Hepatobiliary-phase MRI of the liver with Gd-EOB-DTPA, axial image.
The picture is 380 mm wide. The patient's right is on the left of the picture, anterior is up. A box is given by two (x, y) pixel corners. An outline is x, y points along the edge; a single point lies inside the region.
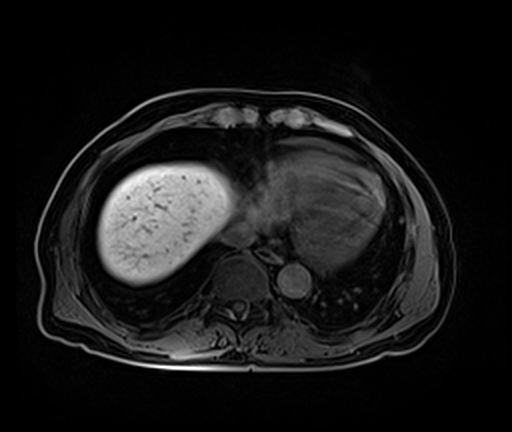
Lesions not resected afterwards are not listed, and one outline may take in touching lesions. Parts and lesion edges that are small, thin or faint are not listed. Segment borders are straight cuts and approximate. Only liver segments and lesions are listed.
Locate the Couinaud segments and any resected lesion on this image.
Segment II is seen at outline (206, 168) (217, 174) (227, 184) (231, 194) (231, 213) (221, 225) (218, 221) (218, 212) (216, 211) (212, 186). Segment IV lies at outline (170, 164) (197, 164) (207, 170) (219, 222) (219, 227) (215, 231) (198, 223) (177, 207) (130, 179) (132, 174) (144, 168). Segment VII: outline (100, 248) (195, 248) (195, 251) (169, 273) (136, 283) (114, 275) (106, 267). Segment VIII lies at outline (126, 178) (143, 186) (213, 233) (197, 249) (100, 247) (98, 228) (104, 206) (110, 194).